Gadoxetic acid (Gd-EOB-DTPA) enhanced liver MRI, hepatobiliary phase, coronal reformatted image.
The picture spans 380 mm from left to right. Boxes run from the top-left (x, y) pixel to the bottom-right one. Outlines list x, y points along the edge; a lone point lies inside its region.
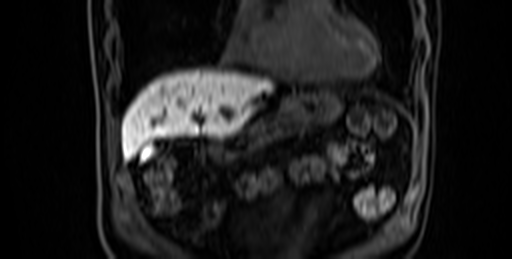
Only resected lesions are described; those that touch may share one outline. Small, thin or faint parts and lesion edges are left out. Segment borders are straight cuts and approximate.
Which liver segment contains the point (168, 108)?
Couinaud segment IV.
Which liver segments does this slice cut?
Couinaud segments II, III and IV.